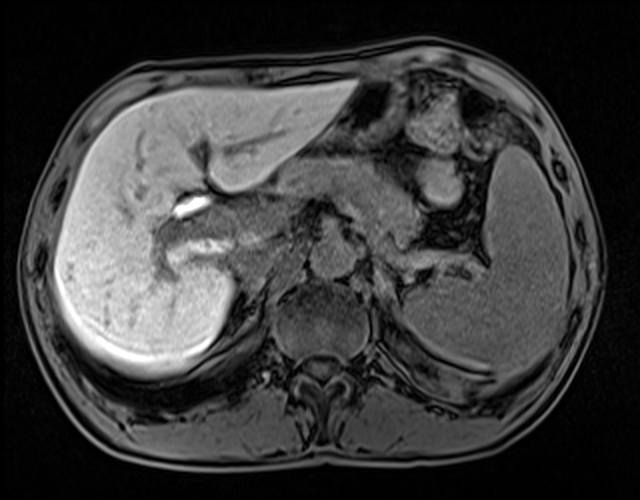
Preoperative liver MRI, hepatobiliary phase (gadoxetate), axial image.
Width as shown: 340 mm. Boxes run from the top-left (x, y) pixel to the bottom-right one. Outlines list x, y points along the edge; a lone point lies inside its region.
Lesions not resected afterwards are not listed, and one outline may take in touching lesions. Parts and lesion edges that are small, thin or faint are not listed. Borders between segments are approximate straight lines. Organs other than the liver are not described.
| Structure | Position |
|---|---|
| segment 3 | outline 340,78 359,80 359,85 351,90 319,133 259,183 239,191 222,191 216,187 208,165 208,90 277,90 |
| segment 4 | outline 190,88 207,90 207,137 194,143 189,152 201,172 201,179 193,187 174,191 135,159 102,141 100,134 126,108 154,96 |
| segment 5 | outline 98,138 135,160 175,192 171,213 180,226 194,234 225,238 231,247 227,251 56,257 70,196 84,158 |
| segment 6 | outline 178,252 225,252 223,265 231,274 231,301 213,339 185,365 163,375 126,373 98,359 66,319 56,287 56,258 |
This slice passes through no resected lesion.